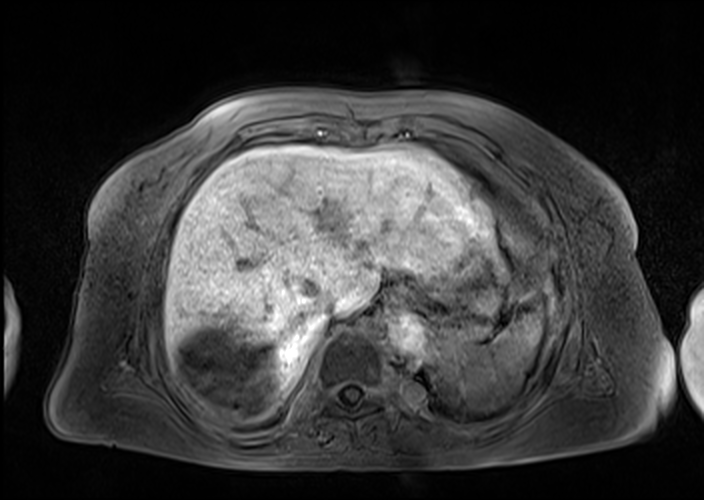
Hepatobiliary-phase MRI of the liver with Gd-EOB-DTPA, transverse slice.
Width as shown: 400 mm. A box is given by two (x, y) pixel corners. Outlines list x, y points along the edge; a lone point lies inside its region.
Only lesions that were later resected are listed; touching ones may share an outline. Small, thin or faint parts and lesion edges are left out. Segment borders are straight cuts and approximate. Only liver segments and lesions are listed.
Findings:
- Segment I: outline (344, 268) (369, 268) (377, 272) (379, 291) (347, 317) (336, 317) (334, 304) (322, 297) (322, 282)
- Segment II: outline (388, 148) (431, 154) (463, 180) (469, 195) (493, 212) (495, 241) (507, 260) (505, 271) (492, 273) (474, 267) (461, 275) (418, 281) (409, 275) (352, 267) (354, 152)
- Segment IV: outline (270, 146) (305, 146) (336, 152) (353, 150) (351, 267) (344, 267) (322, 281) (218, 171) (218, 166) (232, 158)
- Segment VII: outline (320, 308) (325, 325) (309, 348) (309, 357) (295, 385) (267, 413) (247, 421) (218, 421) (198, 411) (182, 393) (172, 369) (164, 316)
- Segment VIII: outline (216, 168) (321, 280) (320, 289) (306, 279) (299, 293) (306, 298) (321, 294) (325, 300) (323, 307) (164, 315) (164, 288) (178, 220) (196, 184)
- Focal liver lesion: outline (204, 324) (233, 324) (271, 340) (277, 354) (279, 397) (269, 409) (247, 419) (218, 417) (200, 411) (182, 393) (172, 369) (172, 352) (184, 334); in segment VII; 66 mm across on this slice; darker than the surrounding parenchyma